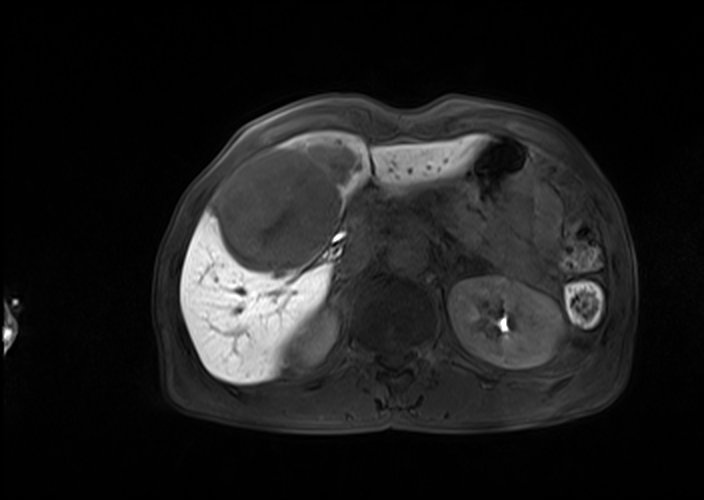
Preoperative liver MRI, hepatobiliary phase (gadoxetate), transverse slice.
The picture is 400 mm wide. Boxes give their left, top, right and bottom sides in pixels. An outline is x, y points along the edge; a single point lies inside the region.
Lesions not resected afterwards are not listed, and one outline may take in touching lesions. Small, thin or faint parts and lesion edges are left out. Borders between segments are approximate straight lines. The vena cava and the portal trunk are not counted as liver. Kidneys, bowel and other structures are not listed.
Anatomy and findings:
- Liver: left=180, top=132, right=369, bottom=383 and left=370, top=134, right=489, bottom=193
- Right paraspinal muscle group (erector spinae): (336, 396)
- Left paraspinal muscle group (erector spinae): (454, 397)
- Lesion: left=206, top=136, right=363, bottom=277; located in segment V, extending into segment IV; longest diameter 95 mm here; hypointense to the surrounding liver